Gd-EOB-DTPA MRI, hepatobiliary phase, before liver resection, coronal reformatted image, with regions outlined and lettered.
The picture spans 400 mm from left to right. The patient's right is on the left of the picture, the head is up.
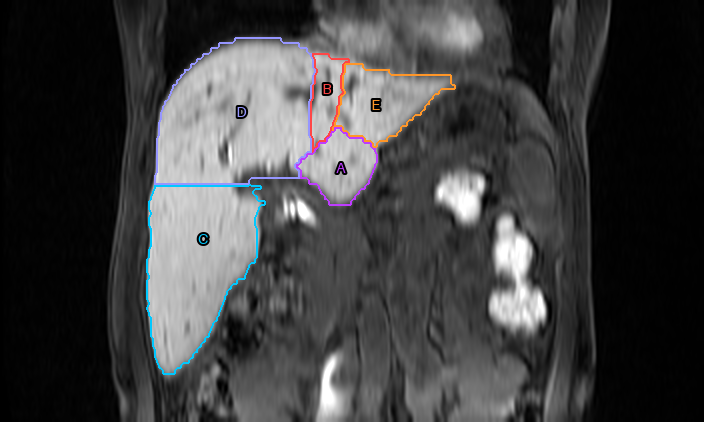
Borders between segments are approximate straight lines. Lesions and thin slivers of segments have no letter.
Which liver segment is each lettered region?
A: S1
B: S4
C: S5
D: S8
E: S2